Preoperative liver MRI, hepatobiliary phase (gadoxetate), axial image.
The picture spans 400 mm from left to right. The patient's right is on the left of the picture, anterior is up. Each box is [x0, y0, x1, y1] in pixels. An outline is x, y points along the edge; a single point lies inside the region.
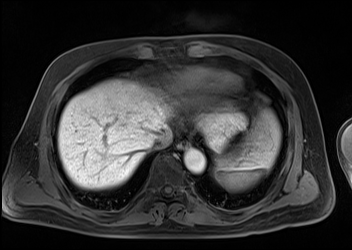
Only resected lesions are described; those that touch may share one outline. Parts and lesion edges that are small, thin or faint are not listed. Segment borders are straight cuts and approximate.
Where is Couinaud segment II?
Outline 157,99 166,102 169,108 170,118 168,121 168,125 165,128 163,128 162,120 160,118 160,109 158,106 and box [199, 113, 247, 152].
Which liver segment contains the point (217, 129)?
Couinaud segment II.
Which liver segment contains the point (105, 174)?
Couinaud segment VII.
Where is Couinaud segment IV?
Outline 116,80 138,83 156,98 159,109 159,118 161,120 163,129 160,133 85,92 97,85.
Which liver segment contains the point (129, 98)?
Couinaud segment IV.
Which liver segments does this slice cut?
Couinaud segments II, IV, VII and VIII.